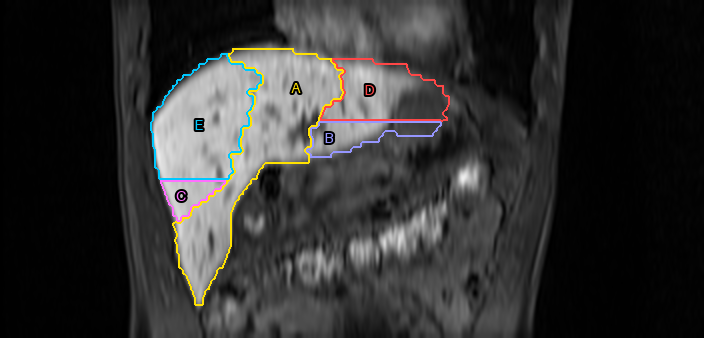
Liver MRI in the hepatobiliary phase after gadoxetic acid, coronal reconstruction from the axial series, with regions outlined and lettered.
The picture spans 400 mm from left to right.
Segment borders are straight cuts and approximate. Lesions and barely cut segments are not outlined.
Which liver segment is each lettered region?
A: Couinaud segment IV
B: Couinaud segment III
C: Couinaud segment V
D: Couinaud segment II
E: Couinaud segment VIII